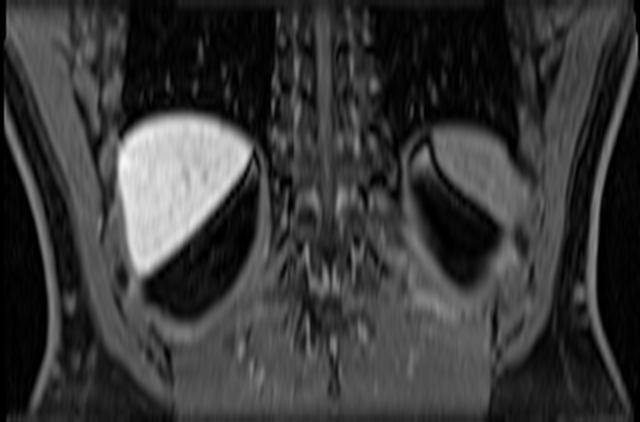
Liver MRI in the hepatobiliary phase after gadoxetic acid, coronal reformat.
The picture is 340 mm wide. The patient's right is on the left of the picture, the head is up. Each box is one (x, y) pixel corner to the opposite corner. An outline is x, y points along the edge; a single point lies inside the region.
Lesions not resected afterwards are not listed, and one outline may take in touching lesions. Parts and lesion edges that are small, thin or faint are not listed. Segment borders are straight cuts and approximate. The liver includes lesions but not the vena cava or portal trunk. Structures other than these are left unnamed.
Liver: (120, 112) to (247, 269). The spleen is seen at (438, 132) to (521, 223).
This slice passes through no resected lesion.